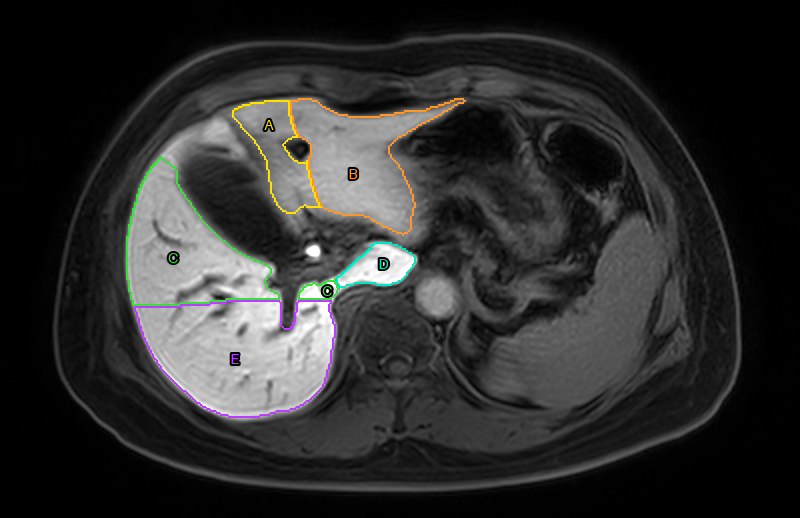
Gadoxetic acid (Gd-EOB-DTPA) enhanced liver MRI, hepatobiliary phase, transverse slice, with regions outlined and lettered.
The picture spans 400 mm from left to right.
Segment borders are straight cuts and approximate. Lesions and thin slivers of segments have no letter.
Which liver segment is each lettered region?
A: segment 4
B: segment 3
C: segment 5
D: segment 1
E: segment 6